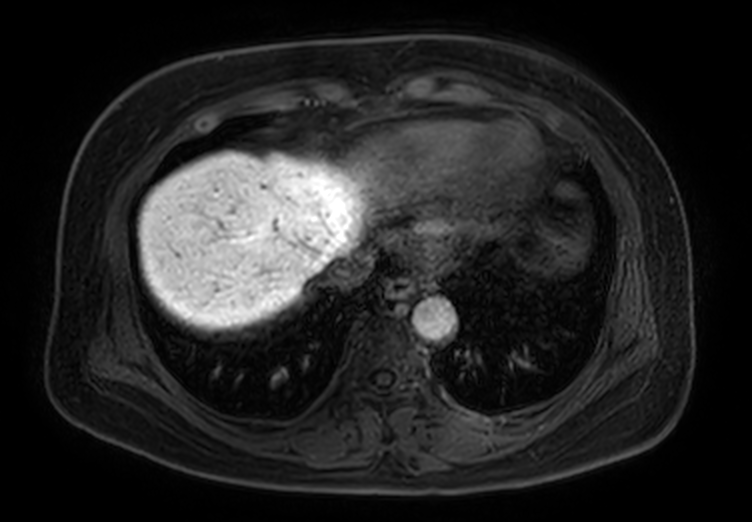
Hepatobiliary-phase MRI of the liver with Gd-EOB-DTPA, transverse slice.
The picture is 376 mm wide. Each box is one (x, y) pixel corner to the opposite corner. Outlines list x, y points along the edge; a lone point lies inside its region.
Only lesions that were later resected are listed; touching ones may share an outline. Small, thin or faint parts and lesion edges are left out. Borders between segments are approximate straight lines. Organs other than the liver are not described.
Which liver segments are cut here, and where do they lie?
Segment II: outline 342,174 348,180 357,180 361,184 361,189 359,190 361,194 361,205 359,206 357,217 353,220 353,231 350,225 350,214 348,213 348,202 346,201 346,190 344,189 344,178. Segment IV is seen at outline 224,152 254,158 283,154 339,170 351,226 347,243 324,259 220,155. Segment VII occupies outline 148,278 279,278 303,283 289,303 265,317 239,325 206,327 174,313 154,293. Segment VIII occupies outline 216,154 325,260 313,275 307,279 146,277 140,249 140,216 148,196 178,170.
No resected lesion lies on this slice.